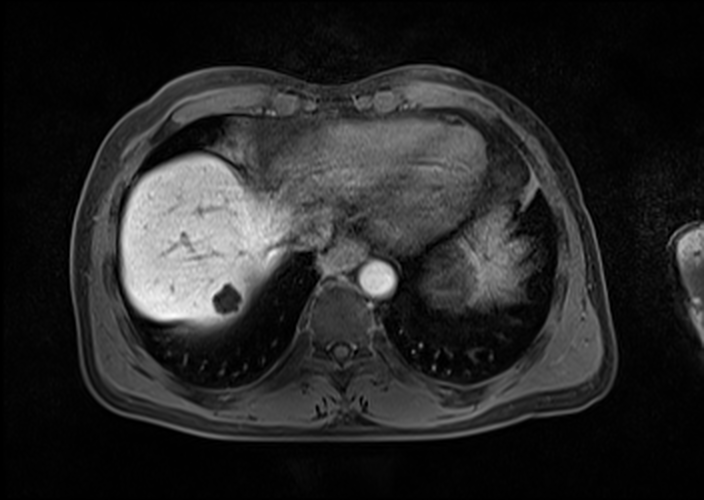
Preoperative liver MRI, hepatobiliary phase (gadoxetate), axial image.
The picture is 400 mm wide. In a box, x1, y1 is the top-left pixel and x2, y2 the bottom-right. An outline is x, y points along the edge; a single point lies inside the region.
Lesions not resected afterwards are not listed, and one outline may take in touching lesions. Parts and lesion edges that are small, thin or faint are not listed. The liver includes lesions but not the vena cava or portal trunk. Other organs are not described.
The liver lies at outline 190,154 215,156 235,174 248,194 262,202 277,204 289,218 289,233 279,244 279,249 283,250 281,259 255,293 247,298 239,313 223,325 194,325 140,313 130,303 124,287 120,230 128,196 146,172.
This slice passes through no resected lesion.